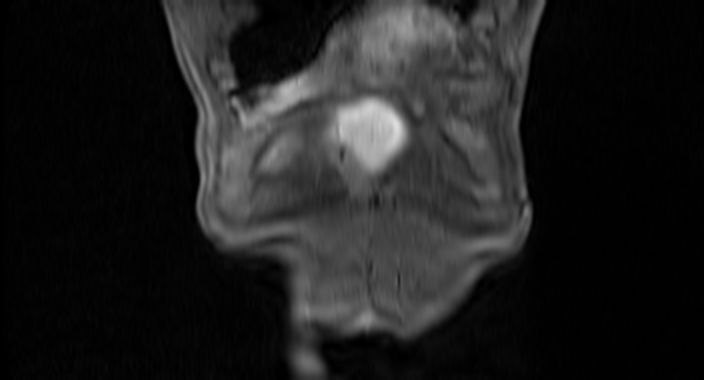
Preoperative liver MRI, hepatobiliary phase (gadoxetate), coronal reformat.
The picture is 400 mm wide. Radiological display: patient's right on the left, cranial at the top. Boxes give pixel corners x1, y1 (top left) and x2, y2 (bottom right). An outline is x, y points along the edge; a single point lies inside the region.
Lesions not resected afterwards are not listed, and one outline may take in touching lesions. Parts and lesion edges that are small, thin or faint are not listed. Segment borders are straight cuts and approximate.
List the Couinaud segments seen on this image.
Segments II and III.
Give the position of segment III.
Outline 340,143 411,143 411,146 401,147 394,157 387,159 384,168 361,168 359,163 350,162 354,156 352,149 341,147.
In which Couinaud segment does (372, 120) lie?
Segment II.